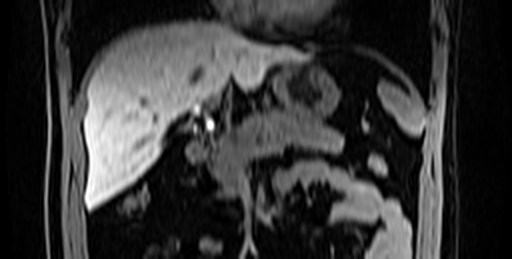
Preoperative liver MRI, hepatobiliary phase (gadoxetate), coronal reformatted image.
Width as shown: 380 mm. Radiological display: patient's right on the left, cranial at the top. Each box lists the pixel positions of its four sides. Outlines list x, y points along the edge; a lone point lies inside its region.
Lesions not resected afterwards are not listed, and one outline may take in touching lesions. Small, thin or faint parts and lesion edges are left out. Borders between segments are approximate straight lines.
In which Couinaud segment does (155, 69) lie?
S8.
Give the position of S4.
left=198, top=24, right=239, bottom=104.
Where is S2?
Outline (241, 36) (244, 40) (252, 40) (255, 45) (271, 45) (273, 49) (276, 45) (285, 45) (287, 49) (305, 53) (307, 59) (302, 60) (300, 64) (268, 64) (260, 80) (237, 80) (234, 69).
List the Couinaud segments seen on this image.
S2, S4, S5 and S8.